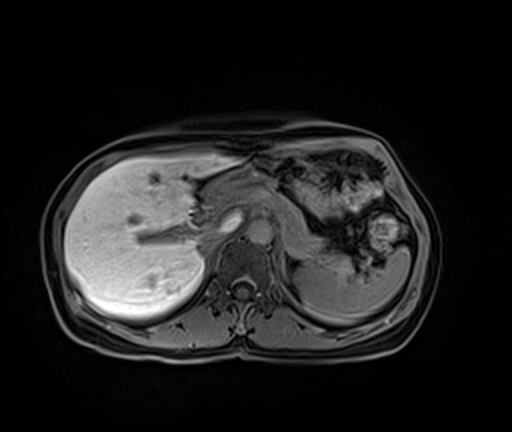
Liver MRI in the hepatobiliary phase after gadoxetic acid, transverse slice.
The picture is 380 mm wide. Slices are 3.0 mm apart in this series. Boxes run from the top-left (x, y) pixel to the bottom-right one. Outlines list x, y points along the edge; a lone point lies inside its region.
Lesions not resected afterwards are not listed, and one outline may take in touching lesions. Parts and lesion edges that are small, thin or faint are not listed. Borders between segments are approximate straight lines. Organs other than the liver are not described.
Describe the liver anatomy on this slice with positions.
Segment 1 occupies (220, 214) to (241, 233). Segment 3 lies at (186, 154) to (237, 177). Segment 4 lies at outline 186,156 193,157 189,160 181,181 189,188 191,205 181,221 158,207 141,189 114,169 116,164 132,158. Segment 5 occupies outline 110,168 129,180 158,208 179,220 179,223 165,229 146,233 143,236 144,242 181,244 191,240 195,247 127,255 66,255 66,226 78,200 86,188. Segment 6 is seen at (66, 248) to (203, 315). Focal liver lesion: (148, 170) to (161, 185), located in segment 4, longest diameter 12 mm here, hypointense relative to the liver.